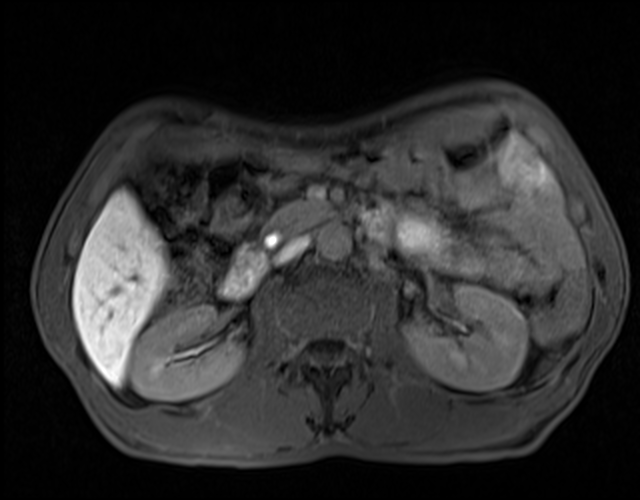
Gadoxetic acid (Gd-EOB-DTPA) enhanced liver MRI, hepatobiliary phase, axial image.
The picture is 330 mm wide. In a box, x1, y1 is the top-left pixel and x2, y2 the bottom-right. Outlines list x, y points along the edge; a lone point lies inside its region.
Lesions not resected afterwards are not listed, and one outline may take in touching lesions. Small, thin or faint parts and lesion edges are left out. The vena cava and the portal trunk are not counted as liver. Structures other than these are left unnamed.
The liver occupies x1=72 y1=186 x2=167 y2=389. The right back muscle group (paraspinal) lies at (263, 413). The left back muscle group (paraspinal) is seen at (394, 409).